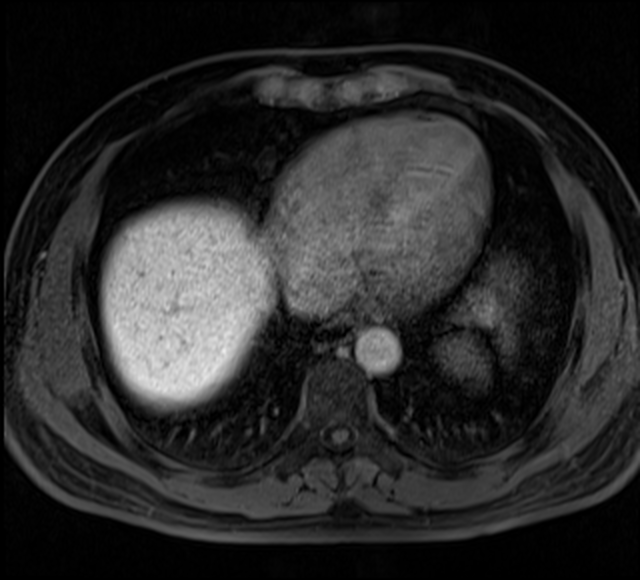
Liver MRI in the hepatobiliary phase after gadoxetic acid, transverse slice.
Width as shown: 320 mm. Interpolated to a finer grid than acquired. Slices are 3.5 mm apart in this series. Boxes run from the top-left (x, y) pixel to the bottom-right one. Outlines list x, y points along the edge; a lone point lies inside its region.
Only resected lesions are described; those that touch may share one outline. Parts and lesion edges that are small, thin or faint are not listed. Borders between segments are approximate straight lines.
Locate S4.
Outline 192,206 217,208 239,220 257,250 265,278 265,297 152,215 168,208.
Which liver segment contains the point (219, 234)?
S4.
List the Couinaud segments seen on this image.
S4, S7 and S8.
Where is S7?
Outline 246,336 247,343 233,369 221,381 193,399 172,401 146,397 122,375 122,372 134,368.